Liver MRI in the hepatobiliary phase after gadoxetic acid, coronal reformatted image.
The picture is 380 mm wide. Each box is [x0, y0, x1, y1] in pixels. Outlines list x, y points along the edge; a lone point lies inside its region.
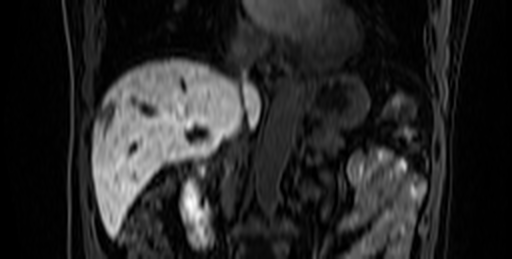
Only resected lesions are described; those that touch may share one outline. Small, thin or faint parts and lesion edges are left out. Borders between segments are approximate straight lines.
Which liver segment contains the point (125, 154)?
Couinaud segment V.
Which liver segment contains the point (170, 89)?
Couinaud segment VIII.
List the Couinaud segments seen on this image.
Couinaud segments I, V and VIII.
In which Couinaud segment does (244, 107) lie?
Couinaud segment I.
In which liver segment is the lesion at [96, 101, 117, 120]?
Couinaud segment VIII.
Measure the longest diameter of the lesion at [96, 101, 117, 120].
About 20 mm.